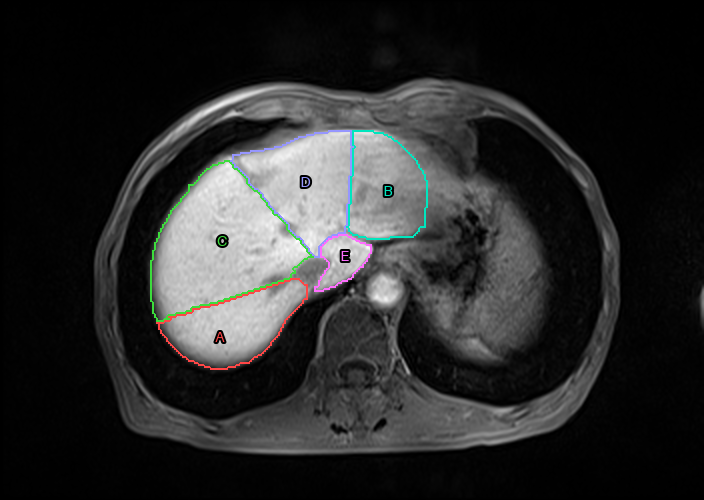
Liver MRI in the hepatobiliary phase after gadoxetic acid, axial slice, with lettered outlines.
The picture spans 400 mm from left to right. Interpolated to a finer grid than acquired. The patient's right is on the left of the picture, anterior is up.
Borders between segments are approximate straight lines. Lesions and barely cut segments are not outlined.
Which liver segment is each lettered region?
A: segment VII
B: segment II
C: segment VIII
D: segment IV
E: segment I